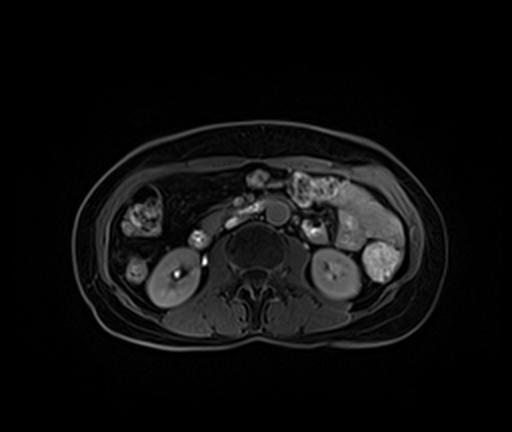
Liver MRI in the hepatobiliary phase after gadoxetic acid, axial image.
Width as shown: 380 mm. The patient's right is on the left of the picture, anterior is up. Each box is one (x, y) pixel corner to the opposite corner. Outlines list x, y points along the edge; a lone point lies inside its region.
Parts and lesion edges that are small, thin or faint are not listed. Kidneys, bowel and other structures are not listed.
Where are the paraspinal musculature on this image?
The right paraspinal musculature occupies outline 214,296 221,296 228,302 241,302 241,305 245,306 247,325 239,333 218,333 216,326 210,325 209,337 182,337 177,331 172,331 164,325 162,320 168,312 193,306 196,302. The left paraspinal musculature is seen at outline 288,296 307,298 318,306 339,306 351,314 351,319 343,327 332,327 325,331 306,333 304,326 300,325 297,333 274,333 266,327 266,310 272,302 285,300.